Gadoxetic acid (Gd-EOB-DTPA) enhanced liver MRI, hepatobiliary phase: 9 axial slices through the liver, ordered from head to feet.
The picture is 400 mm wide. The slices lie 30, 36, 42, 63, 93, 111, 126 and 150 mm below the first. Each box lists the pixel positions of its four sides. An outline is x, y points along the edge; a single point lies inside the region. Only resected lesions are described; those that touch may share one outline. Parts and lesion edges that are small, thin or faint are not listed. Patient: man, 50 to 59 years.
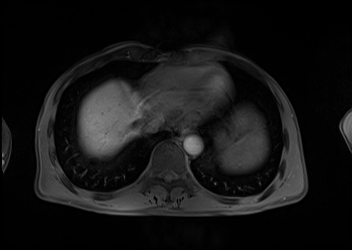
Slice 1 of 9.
Seen here: the liver.
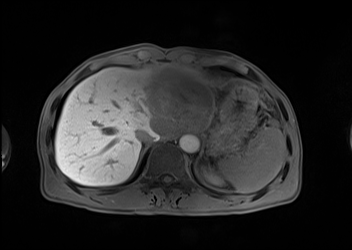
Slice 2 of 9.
Seen here: the liver. Hepatic lesion at left=143, top=66, right=213, bottom=137, longest diameter 85 mm here, darker than the surrounding parenchyma.
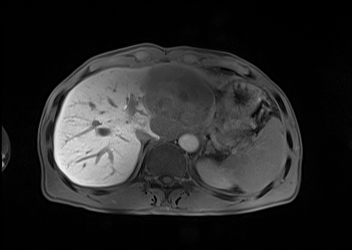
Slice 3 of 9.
Seen here: the liver. Hepatic lesion at left=139, top=64, right=215, bottom=140, measuring 90 mm on this slice, hypointense relative to the liver.
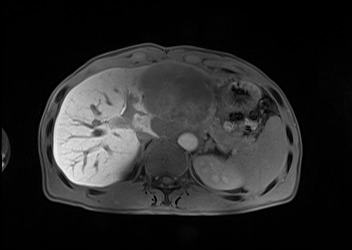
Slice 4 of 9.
Seen here: the liver. Hepatic lesion at left=138, top=61, right=216, bottom=136, measuring 95 mm on this slice, hypointense relative to the liver.
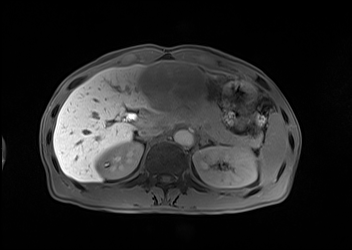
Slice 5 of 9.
Seen here: the liver. Hepatic lesion at left=137, top=62, right=208, bottom=113, measuring 84 mm on this slice, darker than the surrounding parenchyma.
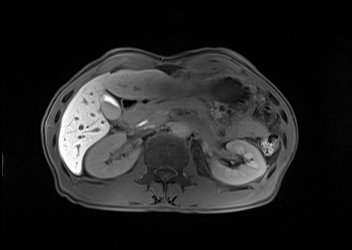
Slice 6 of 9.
Seen here: the liver.
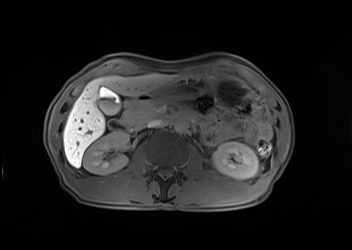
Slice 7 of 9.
Seen here: the liver.
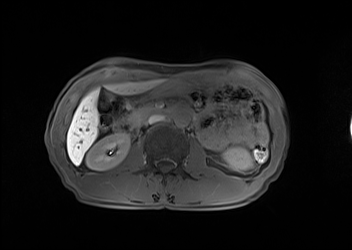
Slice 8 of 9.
Seen here: the liver.
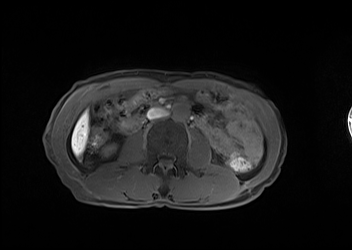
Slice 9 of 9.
Seen here: the liver.
Impression: hepatic lesion, up to 96 mm across; later resected. Pathology after resection: hepatocellular carcinoma.